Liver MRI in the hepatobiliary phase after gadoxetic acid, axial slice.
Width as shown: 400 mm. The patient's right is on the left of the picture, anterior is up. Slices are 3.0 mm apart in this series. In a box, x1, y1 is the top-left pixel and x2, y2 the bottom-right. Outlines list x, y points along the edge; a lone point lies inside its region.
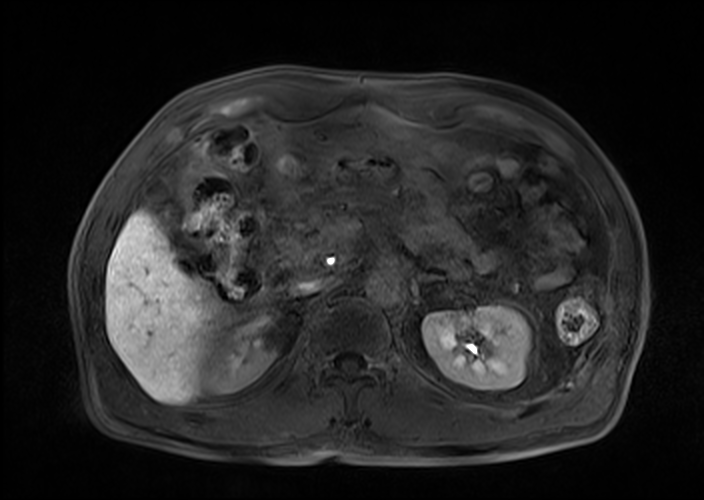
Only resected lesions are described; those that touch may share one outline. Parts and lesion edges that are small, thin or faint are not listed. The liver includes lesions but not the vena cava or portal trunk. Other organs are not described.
Liver: outline 134,216 147,218 163,238 173,265 191,282 195,290 193,301 203,314 195,387 187,399 175,403 152,397 140,385 108,335 108,264 124,228. The right back muscle group (paraspinal) lies at (295, 414). The left back muscle group (paraspinal) lies at (405, 414).
No lesion that was later resected is cut by this slice.